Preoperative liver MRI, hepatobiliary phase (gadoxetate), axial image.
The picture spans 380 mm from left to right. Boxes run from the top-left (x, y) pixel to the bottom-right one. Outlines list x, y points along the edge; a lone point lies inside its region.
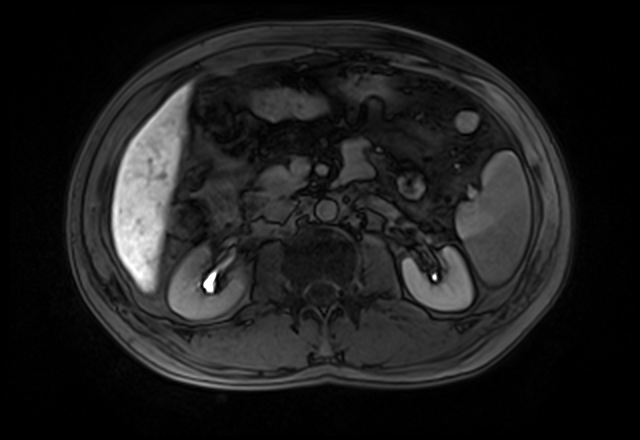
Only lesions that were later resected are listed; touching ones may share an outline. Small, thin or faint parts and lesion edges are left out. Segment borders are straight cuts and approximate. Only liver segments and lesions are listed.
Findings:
- Segment V: (153, 156)
- Segment VI: (138, 218)
This slice passes through no resected lesion.